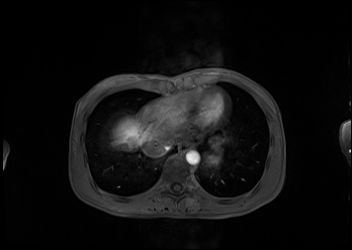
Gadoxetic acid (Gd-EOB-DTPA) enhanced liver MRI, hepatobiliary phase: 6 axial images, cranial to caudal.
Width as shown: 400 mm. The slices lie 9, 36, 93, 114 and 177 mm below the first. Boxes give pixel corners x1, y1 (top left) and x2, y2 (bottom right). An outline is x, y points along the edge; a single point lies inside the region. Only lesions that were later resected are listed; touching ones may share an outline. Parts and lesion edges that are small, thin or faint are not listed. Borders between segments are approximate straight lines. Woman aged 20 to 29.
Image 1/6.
Seen here: segment VIII. Focal liver lesion at x1=115 y1=137 x2=139 y2=152, located in segment VIII, 29 mm across on this slice, hypointense to the surrounding liver.
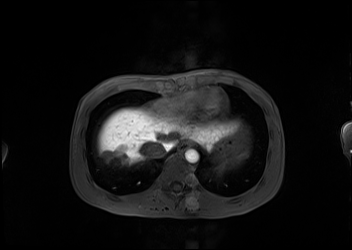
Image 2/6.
Seen here: segments I, II, IV, VII and VIII. Focal liver lesion at x1=99 y1=143 x2=128 y2=168, in segment VII, 36 mm across on this slice, hypointense relative to the liver.
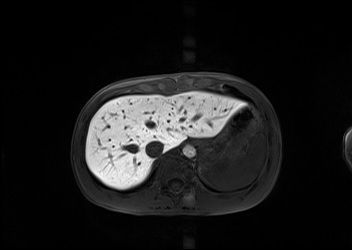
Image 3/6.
Seen here: segments I, II, IV, VII and VIII.
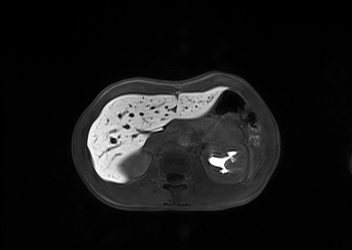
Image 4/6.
Seen here: segments III, IV, V and VI.
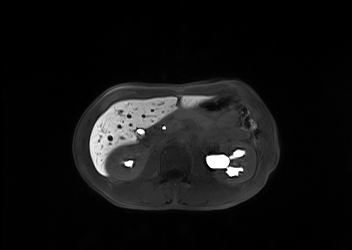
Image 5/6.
Seen here: segments III, IV, V and VI.
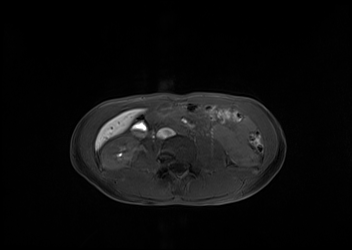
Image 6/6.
Seen here: the liver.
Overall: focal liver lesion in segment VII, up to 36 mm across; later resected. Pathology after resection: teratoma.